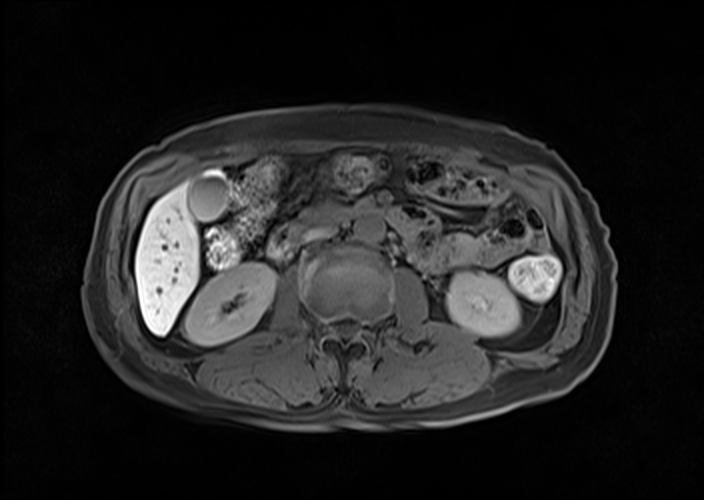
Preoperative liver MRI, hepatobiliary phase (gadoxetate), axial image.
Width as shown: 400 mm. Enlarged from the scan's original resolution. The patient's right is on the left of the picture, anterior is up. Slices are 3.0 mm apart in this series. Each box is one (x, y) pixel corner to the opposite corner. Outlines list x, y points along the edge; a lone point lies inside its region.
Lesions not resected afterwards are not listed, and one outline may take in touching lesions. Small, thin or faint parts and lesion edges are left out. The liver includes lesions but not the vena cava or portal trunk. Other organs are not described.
Liver: (136, 184) to (199, 335). The right paraspinal muscle group is seen at (198, 348) to (333, 405). The left paraspinal muscle group occupies (348, 344) to (483, 409).